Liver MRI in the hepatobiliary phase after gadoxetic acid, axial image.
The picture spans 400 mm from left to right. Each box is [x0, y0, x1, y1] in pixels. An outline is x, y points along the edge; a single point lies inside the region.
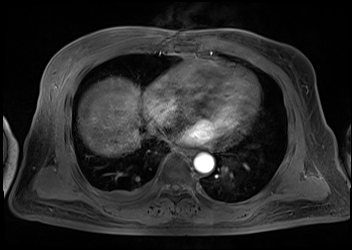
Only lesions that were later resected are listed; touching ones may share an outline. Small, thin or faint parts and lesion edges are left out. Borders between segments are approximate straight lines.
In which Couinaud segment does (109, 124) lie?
Segment 7.
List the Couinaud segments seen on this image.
Segment 7.